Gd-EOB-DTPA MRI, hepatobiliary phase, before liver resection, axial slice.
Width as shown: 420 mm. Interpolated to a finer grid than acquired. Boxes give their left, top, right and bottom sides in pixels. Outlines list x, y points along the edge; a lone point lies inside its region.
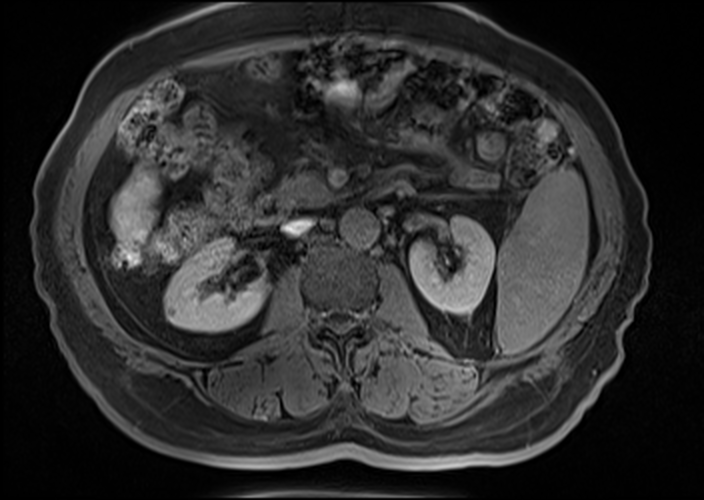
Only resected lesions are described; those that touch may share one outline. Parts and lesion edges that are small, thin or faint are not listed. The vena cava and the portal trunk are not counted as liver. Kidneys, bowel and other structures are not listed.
{"liver": "outline (138, 164) (157, 180) (159, 187) (149, 200) (149, 227) (137, 237) (124, 237) (116, 227) (116, 200) (132, 179)", "spleen": "outline (558, 170) (573, 170) (583, 188) (583, 261) (555, 319) (535, 339) (504, 345) (498, 333) (504, 248) (518, 231) (528, 198) (542, 180)", "right paraspinal muscle group": "outline (292, 346) (299, 346) (304, 356) (315, 352) (331, 360) (335, 375) (321, 409) (305, 415) (288, 415) (280, 409) (277, 417) (254, 417) (226, 405) (208, 391) (206, 378) (210, 372) (244, 362) (271, 364)", "left paraspinal muscle group": "outline (376, 340) (387, 340) (418, 358) (475, 366) (477, 387) (469, 403) (429, 425) (416, 425) (407, 415) (386, 417) (368, 409) (354, 362) (356, 354)"}
This slice passes through no resected lesion.